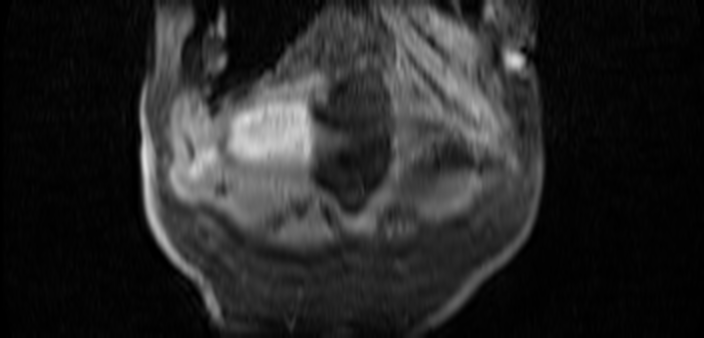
Hepatobiliary-phase MRI of the liver with Gd-EOB-DTPA, coronal reformat.
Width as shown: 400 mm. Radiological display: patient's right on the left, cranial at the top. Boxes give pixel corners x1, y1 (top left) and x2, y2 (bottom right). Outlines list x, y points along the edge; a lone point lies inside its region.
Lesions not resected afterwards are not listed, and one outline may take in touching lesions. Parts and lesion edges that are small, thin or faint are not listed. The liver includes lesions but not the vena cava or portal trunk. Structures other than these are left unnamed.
The liver lies at outline 265,100 303,101 309,125 315,133 311,138 309,157 300,157 298,152 285,152 283,157 259,157 255,163 252,157 240,157 238,152 232,151 230,138 234,117 249,106 262,106.
No lesion that was later resected is cut by this slice.